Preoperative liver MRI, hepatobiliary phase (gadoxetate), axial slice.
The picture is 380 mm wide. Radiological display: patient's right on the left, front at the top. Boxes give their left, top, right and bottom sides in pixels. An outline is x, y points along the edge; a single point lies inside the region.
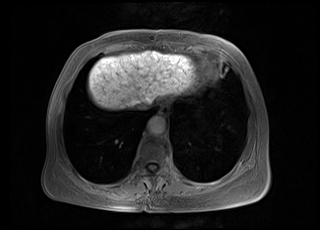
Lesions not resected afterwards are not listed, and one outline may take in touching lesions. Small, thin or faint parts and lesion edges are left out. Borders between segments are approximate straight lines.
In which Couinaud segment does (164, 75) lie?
Segment II.
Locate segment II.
Outline (147, 51) (153, 51) (164, 55) (178, 55) (188, 59) (193, 67) (195, 76) (195, 84) (193, 88) (178, 94) (160, 95) (151, 101) (147, 101) (142, 60) (142, 53).
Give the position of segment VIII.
Outline (90, 77) (101, 82) (124, 98) (132, 102) (133, 104) (120, 108) (107, 108) (99, 105) (93, 99) (90, 91).
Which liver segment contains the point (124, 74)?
Segment IV.
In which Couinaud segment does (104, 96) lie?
Segment VIII.
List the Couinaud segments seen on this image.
Segments II, IV and VIII.